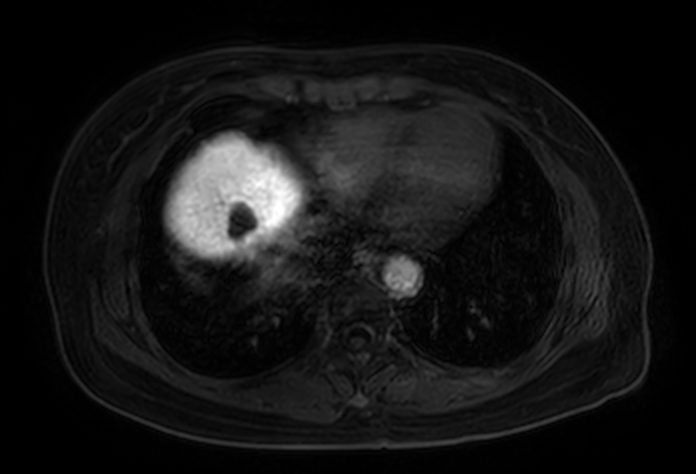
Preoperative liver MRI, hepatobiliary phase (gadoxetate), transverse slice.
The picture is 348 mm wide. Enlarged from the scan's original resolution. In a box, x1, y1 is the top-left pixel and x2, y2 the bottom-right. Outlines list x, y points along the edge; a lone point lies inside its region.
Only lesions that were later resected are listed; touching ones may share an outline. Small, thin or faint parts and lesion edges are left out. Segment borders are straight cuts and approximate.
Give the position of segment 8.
Outline 174,192 277,224 277,227 251,247 220,249 192,245 184,241 168,223 168,204.
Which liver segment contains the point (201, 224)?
Segment 8.
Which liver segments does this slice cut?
Segments 4 and 8.
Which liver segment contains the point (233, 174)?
Segment 4.
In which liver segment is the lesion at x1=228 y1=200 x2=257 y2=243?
Segment 8 with extension into segment 4.
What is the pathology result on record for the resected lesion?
Hepatocellular carcinoma.